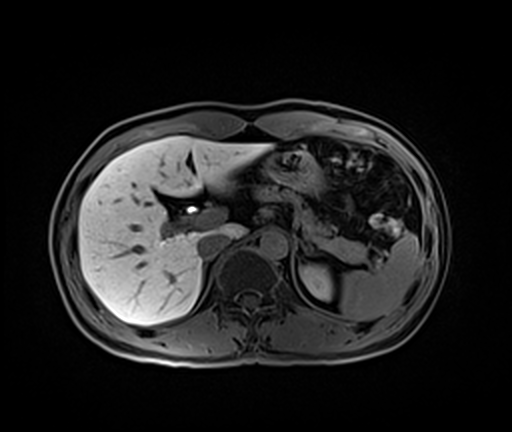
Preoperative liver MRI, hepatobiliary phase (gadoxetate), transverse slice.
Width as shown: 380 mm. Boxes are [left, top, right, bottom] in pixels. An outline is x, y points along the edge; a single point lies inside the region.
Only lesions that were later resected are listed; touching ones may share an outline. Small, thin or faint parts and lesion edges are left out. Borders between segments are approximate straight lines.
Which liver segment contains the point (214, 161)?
Couinaud segment III.
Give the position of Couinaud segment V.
Outline 116,158 121,158 151,186 155,199 165,208 165,219 159,228 161,237 165,240 178,234 199,234 195,249 80,249 78,220 82,200 100,172.
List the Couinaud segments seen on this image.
Couinaud segments I, III, IV, V and VI.